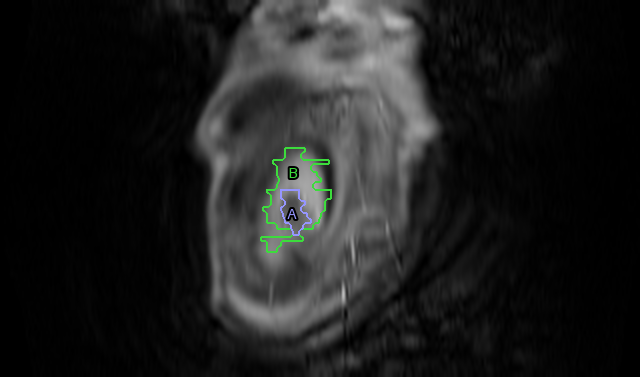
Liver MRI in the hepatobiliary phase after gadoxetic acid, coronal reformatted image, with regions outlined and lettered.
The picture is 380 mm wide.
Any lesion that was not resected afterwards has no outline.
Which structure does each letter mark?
A: hepatic lesion (later resected)
B: liver